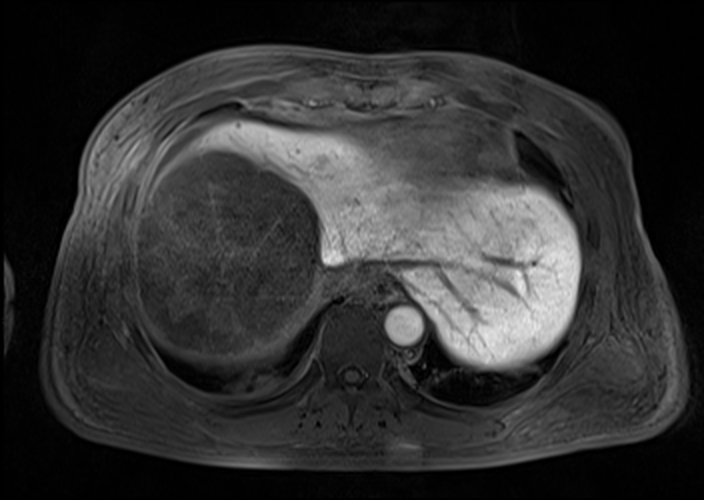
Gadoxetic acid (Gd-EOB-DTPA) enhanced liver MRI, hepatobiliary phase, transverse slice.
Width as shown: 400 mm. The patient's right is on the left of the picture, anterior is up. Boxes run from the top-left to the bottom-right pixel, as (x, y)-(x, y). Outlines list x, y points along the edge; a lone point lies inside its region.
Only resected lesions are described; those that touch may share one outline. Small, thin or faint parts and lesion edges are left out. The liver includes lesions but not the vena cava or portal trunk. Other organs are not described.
The liver occupies (130, 120)-(579, 369). The liver lesion lies at (136, 146)-(323, 357), 122 mm across on this slice, hypointense to the surrounding liver.